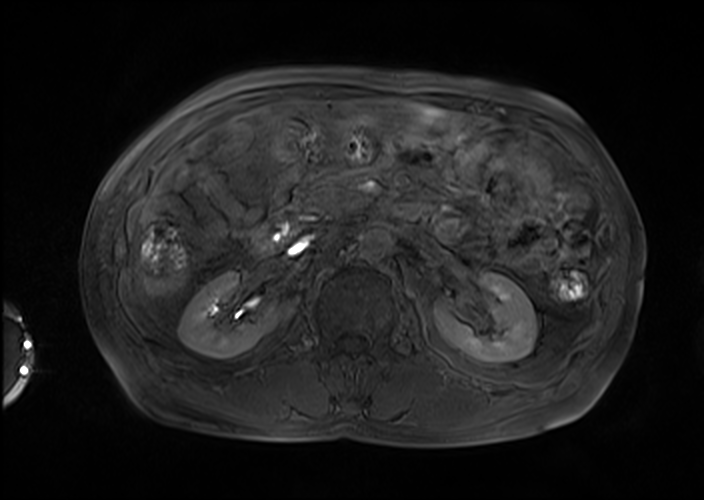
Preoperative liver MRI, hepatobiliary phase (gadoxetate), transverse slice.
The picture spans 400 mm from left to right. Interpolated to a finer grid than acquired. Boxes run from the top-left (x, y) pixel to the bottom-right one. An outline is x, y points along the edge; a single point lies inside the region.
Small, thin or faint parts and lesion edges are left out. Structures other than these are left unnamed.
Anatomy and findings:
- Right paraspinal musculature: (287, 386)
- Left paraspinal musculature: (430, 397)